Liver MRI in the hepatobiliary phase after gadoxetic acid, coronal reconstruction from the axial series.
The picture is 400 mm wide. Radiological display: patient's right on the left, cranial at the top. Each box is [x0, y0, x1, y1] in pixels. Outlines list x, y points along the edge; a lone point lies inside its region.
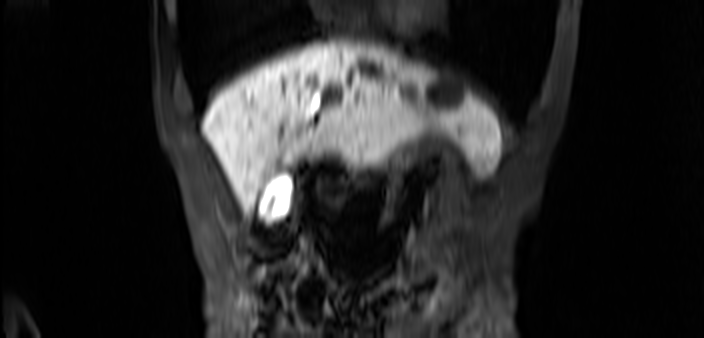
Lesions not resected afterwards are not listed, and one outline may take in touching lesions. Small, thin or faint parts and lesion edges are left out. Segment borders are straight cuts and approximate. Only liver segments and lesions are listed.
{"segment 2": "(376, 73)", "segment 3": "(362, 131)", "segment 4": "(309, 69)", "segment 5": "(247, 152)", "segment 8": "(254, 98)", "liver lesion": "[422, 69, 465, 115]; in segment 2 with extension into segment 3; longest diameter 28 mm here; hypointense to the surrounding liver"}